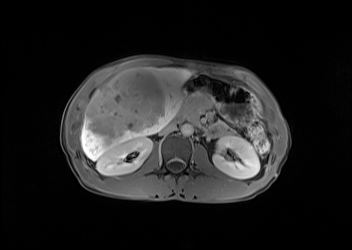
Preoperative liver MRI, hepatobiliary phase (gadoxetate), axial image.
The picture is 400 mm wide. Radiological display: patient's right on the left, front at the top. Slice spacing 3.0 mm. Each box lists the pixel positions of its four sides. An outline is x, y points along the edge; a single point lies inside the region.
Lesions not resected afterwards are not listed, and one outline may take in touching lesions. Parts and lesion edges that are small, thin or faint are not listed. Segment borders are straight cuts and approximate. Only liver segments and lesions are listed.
{"segment IV": "outline (136, 67) (182, 67) (192, 71) (191, 75) (180, 89) (183, 95) (182, 105) (166, 126) (164, 125) (133, 74) (131, 68)", "segment V": "outline (127, 69) (130, 69) (165, 127) (161, 130) (157, 131) (96, 91) (97, 89) (109, 81) (115, 74) (124, 72)", "segment VI": "outline (95, 92) (102, 95) (158, 132) (125, 140) (107, 149) (96, 160) (93, 161) (87, 156) (82, 148) (81, 133) (85, 111)", "lesion": "left=86, top=68, right=166, bottom=146; lying in segments IV, V and VI; longest diameter 104 mm here; hypointense relative to the liver"}